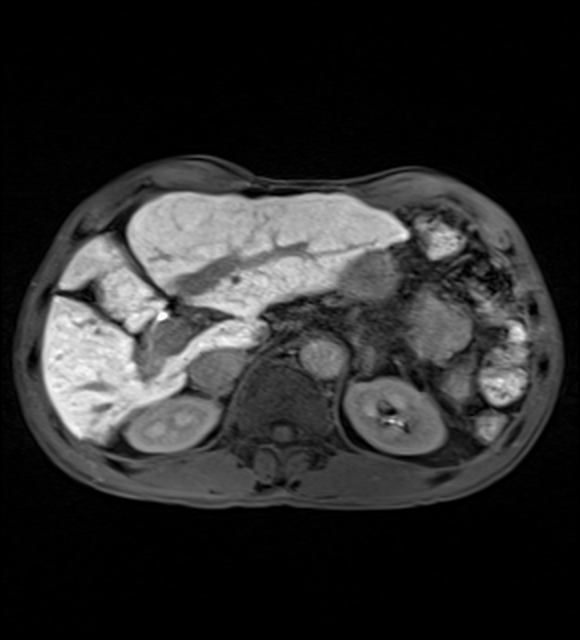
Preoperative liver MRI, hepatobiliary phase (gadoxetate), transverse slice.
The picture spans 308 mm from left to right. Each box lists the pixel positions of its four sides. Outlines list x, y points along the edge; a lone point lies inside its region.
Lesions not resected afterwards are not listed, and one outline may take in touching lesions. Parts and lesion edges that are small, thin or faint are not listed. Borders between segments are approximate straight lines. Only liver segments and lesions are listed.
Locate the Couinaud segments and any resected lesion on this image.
Segment I (caudate lobe) lies at (233, 332). Segment III (left lateral section, inferior): (226, 252). Segment IV (left medial section) lies at (125, 293). Segment VII (right posterior section, superior) lies at (90, 411). Segment VIII (right anterior section, superior) lies at (80, 348). The liver lesion lies at left=250, top=324, right=269, bottom=345, located in segment I, 12 mm across on this slice, hypointense to the surrounding liver.